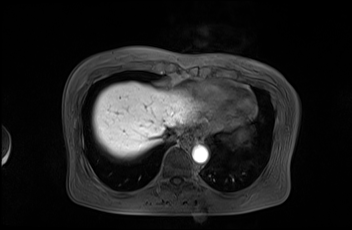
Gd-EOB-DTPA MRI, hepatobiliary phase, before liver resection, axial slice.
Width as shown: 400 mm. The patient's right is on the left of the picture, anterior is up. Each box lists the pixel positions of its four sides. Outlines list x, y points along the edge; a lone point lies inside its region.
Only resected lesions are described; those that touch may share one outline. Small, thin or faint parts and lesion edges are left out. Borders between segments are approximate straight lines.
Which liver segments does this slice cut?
Couinaud segments II, IV, VII and VIII.
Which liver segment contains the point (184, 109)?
Couinaud segment II.
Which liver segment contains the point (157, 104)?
Couinaud segment IV.
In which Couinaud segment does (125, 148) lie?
Couinaud segment VII.